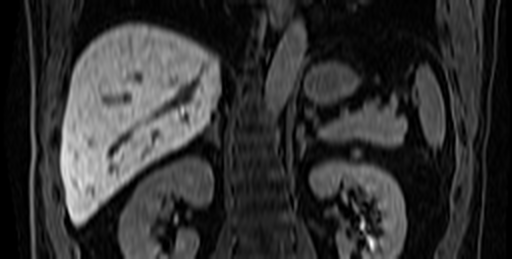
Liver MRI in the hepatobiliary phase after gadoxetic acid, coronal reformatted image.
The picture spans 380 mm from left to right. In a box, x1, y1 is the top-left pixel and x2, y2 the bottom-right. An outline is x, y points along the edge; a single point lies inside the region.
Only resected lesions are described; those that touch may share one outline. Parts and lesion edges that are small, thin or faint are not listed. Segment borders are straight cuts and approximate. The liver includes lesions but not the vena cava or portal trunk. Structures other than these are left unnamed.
The liver lies at outline 117,24 154,24 156,28 166,28 168,32 178,32 180,36 194,40 217,65 217,87 209,120 198,133 184,145 178,145 143,165 77,226 70,217 60,164 70,82 88,45. Spleen: outline 426,65 433,79 437,82 441,94 441,108 445,114 443,118 443,136 438,141 433,141 428,136 420,112 420,98 416,78 420,69 424,69.